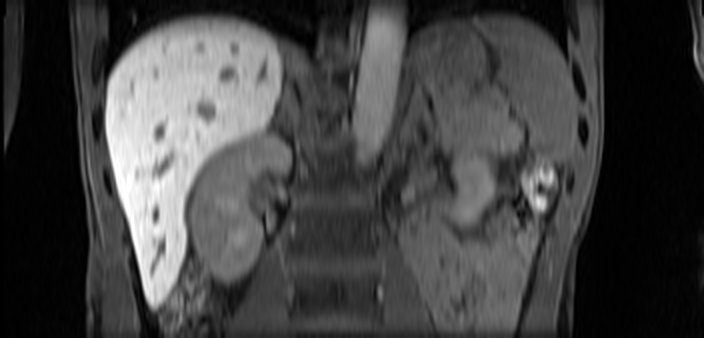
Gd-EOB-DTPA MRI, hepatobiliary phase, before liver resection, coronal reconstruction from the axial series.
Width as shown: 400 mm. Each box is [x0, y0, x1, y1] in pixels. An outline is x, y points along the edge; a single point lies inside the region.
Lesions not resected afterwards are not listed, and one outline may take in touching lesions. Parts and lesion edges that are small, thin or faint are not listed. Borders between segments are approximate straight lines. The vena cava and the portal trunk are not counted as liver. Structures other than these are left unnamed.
{"liver": "outline 181,16 228,16 231,21 268,32 277,43 281,88 271,120 258,131 243,131 234,142 226,142 193,175 183,207 187,257 175,289 169,291 158,311 151,311 116,188 104,112 114,64 155,26 167,26", "spleen": "outline 491,21 530,21 531,30 544,37 559,54 563,64 561,72 571,91 565,96 565,141 569,143 565,157 540,157 546,149 532,146 530,128 504,67 498,38 492,35"}
No resected lesion lies on this slice.